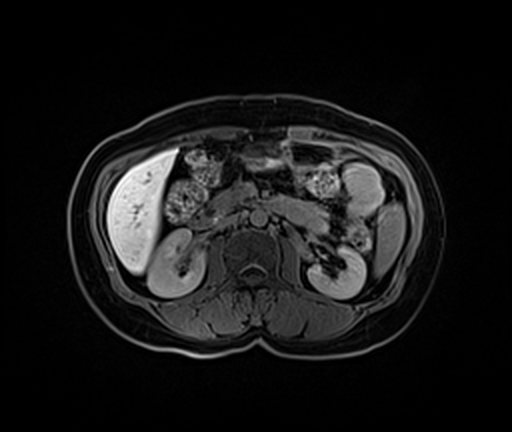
Gadoxetic acid (Gd-EOB-DTPA) enhanced liver MRI, hepatobiliary phase, axial image.
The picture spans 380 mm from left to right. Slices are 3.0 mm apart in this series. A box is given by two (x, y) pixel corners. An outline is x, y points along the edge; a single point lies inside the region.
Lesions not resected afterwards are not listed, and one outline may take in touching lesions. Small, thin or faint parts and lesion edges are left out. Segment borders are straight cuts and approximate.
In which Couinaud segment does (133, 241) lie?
Couinaud segment VI.
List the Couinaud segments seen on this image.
Couinaud segments V and VI.
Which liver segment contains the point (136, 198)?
Couinaud segment V.